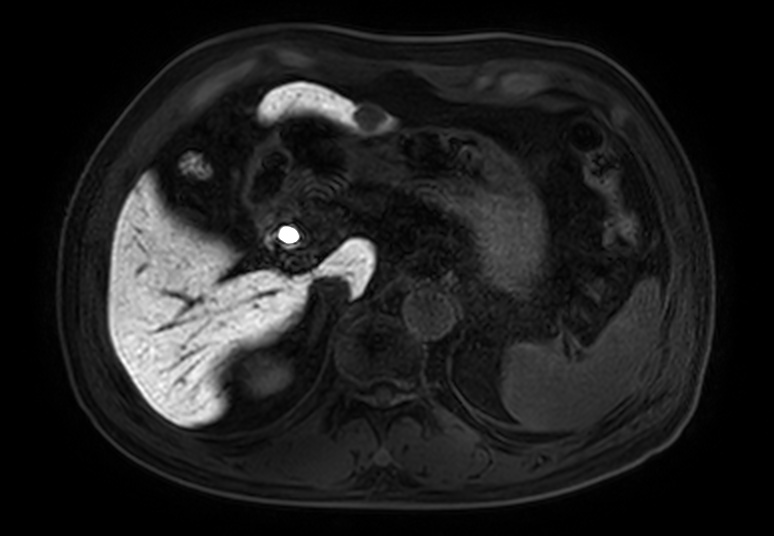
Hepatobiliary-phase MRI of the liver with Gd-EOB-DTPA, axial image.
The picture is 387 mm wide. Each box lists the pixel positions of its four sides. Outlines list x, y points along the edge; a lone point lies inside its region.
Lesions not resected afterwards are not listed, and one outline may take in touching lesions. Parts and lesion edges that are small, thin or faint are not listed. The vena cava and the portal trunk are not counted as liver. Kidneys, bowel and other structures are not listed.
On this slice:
- Liver: outline (152, 170) (173, 217) (194, 234) (223, 244) (233, 256) (228, 278) (273, 270) (311, 280) (309, 293) (295, 313) (292, 309) (271, 331) (236, 345) (217, 366) (213, 387) (219, 411) (205, 423) (172, 423) (156, 413) (136, 391) (112, 343) (112, 246) (124, 206) (136, 184) and outline (278, 80) (319, 82) (341, 94) (346, 100) (359, 104) (362, 108) (387, 110) (393, 116) (393, 123) (383, 131) (370, 131) (359, 125) (357, 127) (352, 125) (349, 119) (335, 113) (318, 111) (313, 107) (296, 107) (291, 111) (286, 111) (285, 115) (277, 119) (270, 117) (268, 125) (264, 123) (264, 118) (260, 117) (258, 108) (264, 92) and outline (352, 242) (367, 244) (373, 250) (373, 259) (375, 260) (373, 277) (365, 286) (363, 293) (359, 295) (354, 293) (352, 284) (339, 273) (322, 271) (314, 275) (316, 270) (321, 268) (334, 254) (337, 254) (346, 244) (351, 244)
- Spleen: outline (640, 282) (657, 286) (657, 317) (651, 345) (629, 389) (593, 423) (569, 429) (530, 429) (512, 417) (500, 395) (502, 358) (512, 348) (524, 346) (581, 354) (600, 339)
This slice passes through no resected lesion.